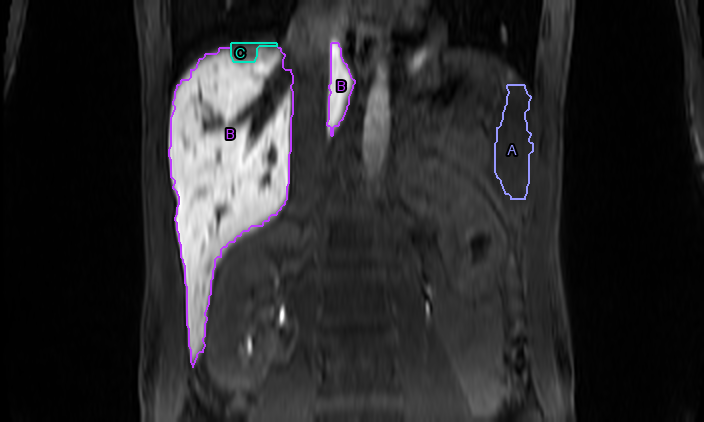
Gd-EOB-DTPA MRI, hepatobiliary phase, before liver resection, coronal reformatted image, with regions outlined and lettered.
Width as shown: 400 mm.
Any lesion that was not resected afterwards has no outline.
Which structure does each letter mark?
A: spleen
B: liver
C: hepatic lesion (later resected)